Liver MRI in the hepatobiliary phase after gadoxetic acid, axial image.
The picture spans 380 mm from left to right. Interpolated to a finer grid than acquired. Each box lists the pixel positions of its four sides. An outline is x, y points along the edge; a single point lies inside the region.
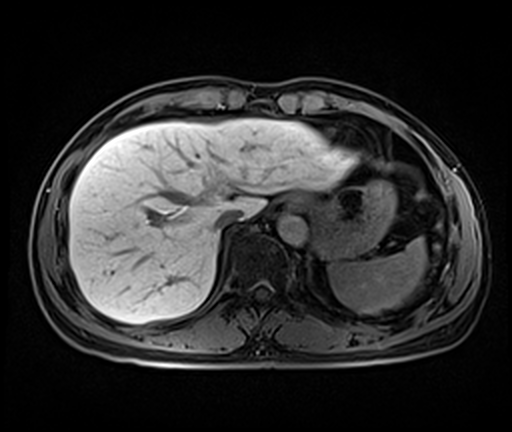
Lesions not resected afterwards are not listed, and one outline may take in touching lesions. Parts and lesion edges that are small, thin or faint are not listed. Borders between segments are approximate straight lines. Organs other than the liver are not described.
Segment I lies at outline (240, 194) (261, 196) (265, 198) (265, 205) (251, 217) (244, 217) (239, 211) (222, 211) (220, 209) (224, 200) (229, 200). Segment II: outline (240, 118) (299, 122) (319, 134) (330, 148) (351, 154) (353, 163) (327, 189) (292, 187) (267, 195) (240, 193) (232, 189) (220, 205) (192, 124) (213, 126). Segment IV: outline (162, 122) (187, 122) (193, 126) (219, 205) (114, 165) (96, 155) (96, 152) (112, 138) (146, 124). Segment VII lies at outline (212, 226) (219, 232) (213, 283) (205, 299) (187, 313) (175, 317) (150, 319) (143, 323) (130, 323) (102, 313) (88, 301) (80, 289) (74, 273) (78, 270). Segment VIII is seen at outline (94, 154) (114, 166) (211, 202) (219, 206) (221, 213) (211, 227) (202, 227) (74, 271) (70, 261) (70, 198) (82, 170).